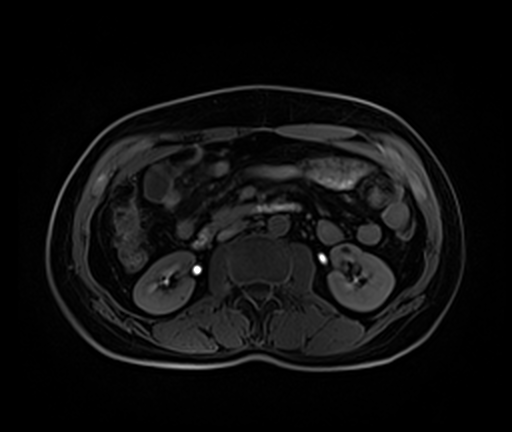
Gadoxetic acid (Gd-EOB-DTPA) enhanced liver MRI, hepatobiliary phase, axial image.
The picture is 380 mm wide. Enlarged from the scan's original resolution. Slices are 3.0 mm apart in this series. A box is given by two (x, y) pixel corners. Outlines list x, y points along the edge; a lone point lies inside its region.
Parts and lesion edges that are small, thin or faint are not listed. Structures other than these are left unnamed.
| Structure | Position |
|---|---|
| right paraspinal musculature | (152, 308)-(249, 351) |
| left paraspinal musculature | (272, 308)-(363, 351) |